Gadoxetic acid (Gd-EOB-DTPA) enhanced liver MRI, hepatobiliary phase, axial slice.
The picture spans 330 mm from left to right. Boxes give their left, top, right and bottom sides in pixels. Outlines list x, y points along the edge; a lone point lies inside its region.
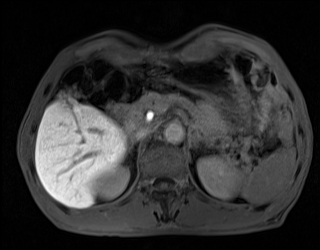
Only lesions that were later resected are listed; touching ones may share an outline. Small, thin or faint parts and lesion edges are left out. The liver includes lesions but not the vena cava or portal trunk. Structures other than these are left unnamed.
{"liver": "outline (70, 97) (73, 97) (85, 105) (96, 108) (109, 117) (120, 128) (125, 137) (124, 149) (121, 155) (95, 176) (91, 185) (94, 202) (85, 208) (69, 207) (53, 197) (41, 183) (35, 169) (36, 137) (39, 122) (46, 108) (57, 98) (65, 101)", "spleen": "outline (280, 149) (286, 152) (290, 149) (294, 150) (294, 164) (288, 179) (279, 192) (267, 201) (261, 203) (250, 202) (241, 193) (247, 178) (254, 172) (255, 168) (260, 163) (271, 157)"}
No resected lesion lies on this slice.